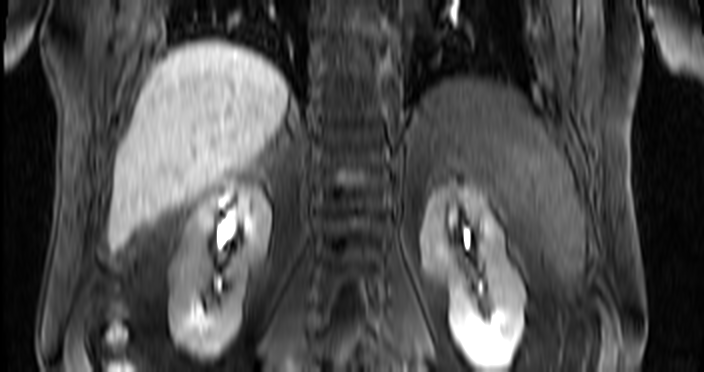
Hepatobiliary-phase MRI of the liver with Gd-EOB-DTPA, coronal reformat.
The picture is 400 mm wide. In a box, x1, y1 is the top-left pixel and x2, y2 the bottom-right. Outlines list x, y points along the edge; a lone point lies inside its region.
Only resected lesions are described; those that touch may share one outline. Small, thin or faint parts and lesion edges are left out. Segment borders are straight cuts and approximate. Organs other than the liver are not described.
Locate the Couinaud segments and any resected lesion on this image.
Segment VI is seen at outline 135,110 285,114 256,162 235,168 226,179 207,179 188,202 163,208 156,220 137,226 131,242 111,255 106,222 114,196 112,170. Segment VII occupies outline 195,41 226,41 229,47 247,47 266,58 285,77 289,94 286,110 136,109 144,82 162,68 171,52 192,47.
This slice passes through no resected lesion.